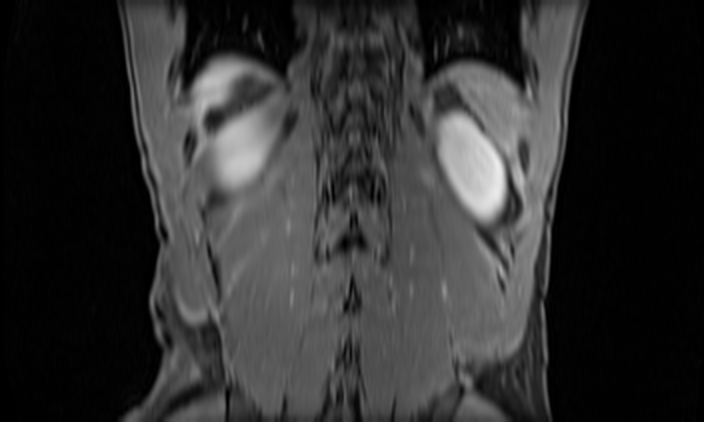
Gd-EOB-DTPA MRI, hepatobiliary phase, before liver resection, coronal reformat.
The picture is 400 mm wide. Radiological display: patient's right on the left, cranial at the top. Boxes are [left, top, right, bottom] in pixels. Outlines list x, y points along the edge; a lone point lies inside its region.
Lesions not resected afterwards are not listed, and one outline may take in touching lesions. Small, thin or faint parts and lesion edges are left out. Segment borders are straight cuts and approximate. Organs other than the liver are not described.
Segment VII (right posterior section, superior) is seen at (214, 86).